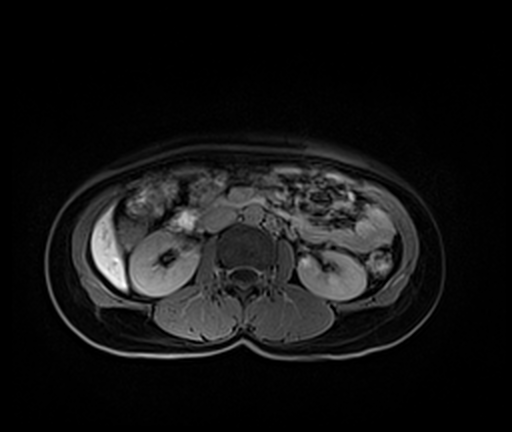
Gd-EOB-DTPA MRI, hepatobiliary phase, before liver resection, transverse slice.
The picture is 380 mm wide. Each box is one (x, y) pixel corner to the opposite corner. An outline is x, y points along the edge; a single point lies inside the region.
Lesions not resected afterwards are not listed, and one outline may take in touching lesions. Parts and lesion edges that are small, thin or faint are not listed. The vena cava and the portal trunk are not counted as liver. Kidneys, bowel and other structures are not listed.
{"liver": "(92, 212) to (125, 289)", "right paraspinal muscle group (erector spinae)": "(156, 292) to (239, 339)", "left paraspinal muscle group (erector spinae)": "(250, 296) to (335, 339)"}
No resected lesion lies on this slice.